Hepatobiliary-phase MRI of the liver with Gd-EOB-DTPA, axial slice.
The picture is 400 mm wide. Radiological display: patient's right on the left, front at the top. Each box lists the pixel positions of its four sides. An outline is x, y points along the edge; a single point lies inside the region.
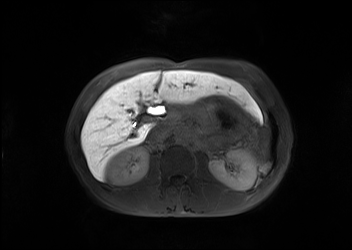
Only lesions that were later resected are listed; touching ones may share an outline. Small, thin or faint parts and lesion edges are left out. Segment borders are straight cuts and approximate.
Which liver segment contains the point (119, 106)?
Segment 5.
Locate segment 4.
Outline (156, 70) (160, 70) (160, 74) (154, 87) (158, 96) (152, 99) (142, 100) (128, 77) (142, 72).
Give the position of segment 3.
Outline (169, 70) (203, 71) (222, 75) (236, 82) (239, 82) (257, 103) (262, 115) (262, 124) (243, 106) (222, 94) (206, 95) (187, 103) (172, 102) (164, 99) (158, 93) (158, 88) (162, 72).
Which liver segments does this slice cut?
Segments 3, 4, 5 and 6.
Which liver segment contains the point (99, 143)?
Segment 6.